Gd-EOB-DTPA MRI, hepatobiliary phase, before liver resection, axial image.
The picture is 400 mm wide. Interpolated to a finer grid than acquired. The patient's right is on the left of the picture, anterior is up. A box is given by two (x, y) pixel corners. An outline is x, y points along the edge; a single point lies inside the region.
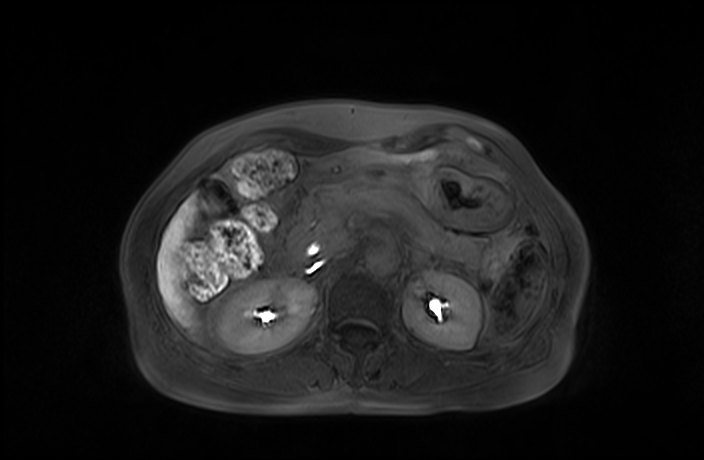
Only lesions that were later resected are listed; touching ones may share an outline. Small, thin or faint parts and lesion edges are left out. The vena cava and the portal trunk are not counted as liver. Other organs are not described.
The liver lies at outline (190, 194) (191, 199) (183, 220) (179, 255) (177, 256) (179, 289) (181, 290) (181, 297) (189, 310) (189, 319) (187, 323) (184, 323) (168, 307) (166, 300) (160, 293) (158, 287) (158, 250) (164, 239) (166, 228) (176, 215) (180, 204) and point (428, 154). The spleen is seen at (492, 248)-(547, 337). Right paraspinal muscle group (erector spinae): (288, 375). The left paraspinal muscle group (erector spinae) lies at (408, 367).
This slice passes through no resected lesion.